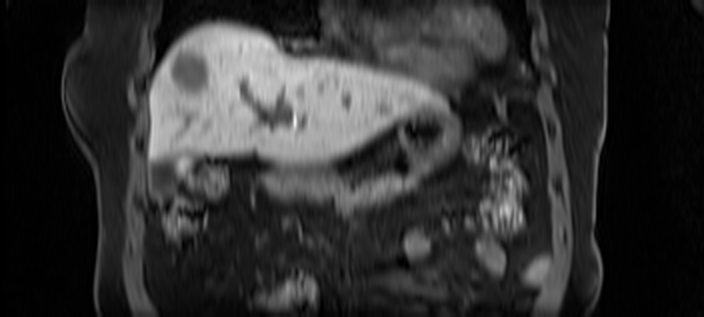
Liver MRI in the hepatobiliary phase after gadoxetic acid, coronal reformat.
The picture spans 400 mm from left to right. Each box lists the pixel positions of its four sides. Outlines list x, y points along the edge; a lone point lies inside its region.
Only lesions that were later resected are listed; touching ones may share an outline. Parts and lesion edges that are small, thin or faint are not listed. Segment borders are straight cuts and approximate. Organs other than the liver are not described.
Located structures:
- Segment 2: outline (310, 58) (328, 58) (330, 63) (362, 63) (365, 69) (382, 69) (385, 74) (412, 74) (415, 79) (424, 79) (431, 90) (443, 96) (445, 109) (294, 110) (310, 77)
- Segment 3: outline (294, 111) (411, 111) (411, 114) (399, 115) (396, 121) (390, 121) (366, 142) (361, 142) (350, 152) (343, 152) (341, 157) (329, 157) (326, 163) (275, 163) (272, 157) (262, 157) (262, 149) (276, 127) (292, 122)
- Segment 4: outline (207, 21) (248, 26) (251, 32) (264, 32) (279, 53) (309, 58) (307, 83) (293, 110) (263, 112) (261, 120) (275, 130) (261, 152) (173, 152) (171, 157) (156, 157) (160, 144) (150, 142) (150, 137) (188, 125) (188, 33)
- Segment 8: outline (183, 37) (187, 37) (187, 125) (152, 126) (152, 85) (162, 64)
- Hepatic lesion: outline (174, 48) (191, 48) (193, 53) (205, 54) (205, 62) (209, 64) (208, 89) (203, 89) (200, 94) (183, 94) (176, 88) (170, 72); located in segments 4 and 8; 30 mm across on this slice; hypointense to the surrounding liver